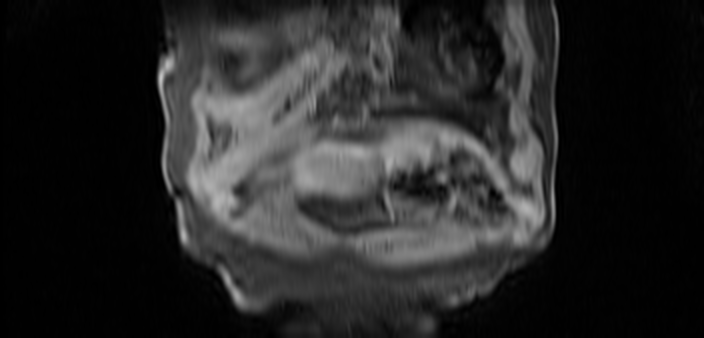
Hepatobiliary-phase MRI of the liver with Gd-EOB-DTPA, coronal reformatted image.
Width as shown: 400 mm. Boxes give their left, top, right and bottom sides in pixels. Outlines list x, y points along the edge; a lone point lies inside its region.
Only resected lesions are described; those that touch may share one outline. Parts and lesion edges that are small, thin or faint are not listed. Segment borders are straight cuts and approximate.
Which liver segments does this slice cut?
Segment III.
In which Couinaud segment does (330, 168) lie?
Segment III.
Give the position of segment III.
(330, 168) and (401, 144).